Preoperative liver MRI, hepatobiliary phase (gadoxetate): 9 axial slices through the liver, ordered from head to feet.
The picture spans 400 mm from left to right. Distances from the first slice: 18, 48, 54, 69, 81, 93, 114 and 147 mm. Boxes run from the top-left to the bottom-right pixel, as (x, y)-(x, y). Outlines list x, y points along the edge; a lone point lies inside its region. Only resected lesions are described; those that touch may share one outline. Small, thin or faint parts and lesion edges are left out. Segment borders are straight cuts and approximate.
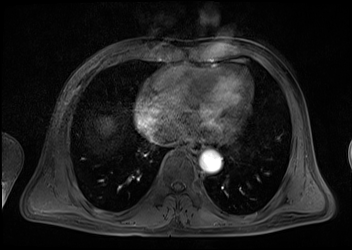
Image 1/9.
Seen here: segment VIII.
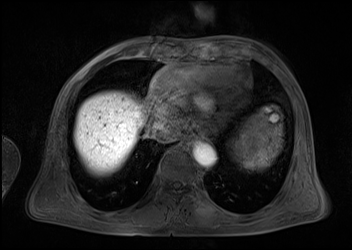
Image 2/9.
Seen here: segments IV, VII and VIII.
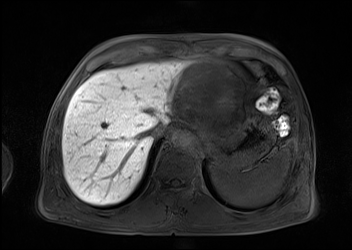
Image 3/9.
Seen here: segments I, II, IV, VII and VIII. Focal liver lesion at (172, 58)-(244, 130), in segment II, longest diameter 93 mm here, hypointense to the surrounding liver.
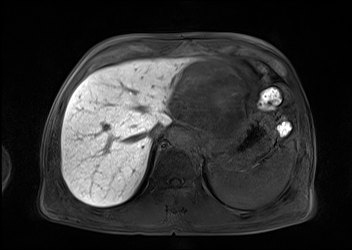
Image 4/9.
Seen here: segments I, II, IV, VII and VIII. Focal liver lesion at (166, 57)-(250, 133), in segment II, longest diameter 100 mm here, hypointense relative to the liver.
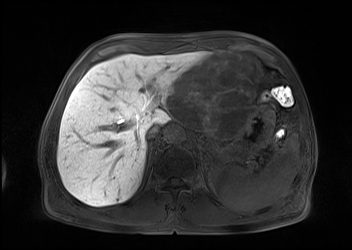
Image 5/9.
Seen here: segments I, II, IV, VII and VIII. Focal liver lesion at (163, 51)-(253, 139), located in segment II, 111 mm across on this slice, hypointense to the surrounding liver.
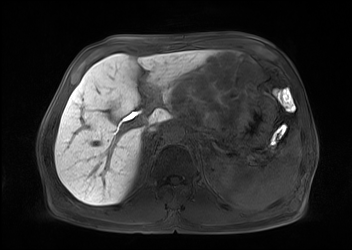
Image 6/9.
Seen here: segments I, III, IV, VII and VIII. Focal liver lesion at (164, 50)-(269, 134), located in segment III, longest diameter 121 mm here, hypointense relative to the liver.
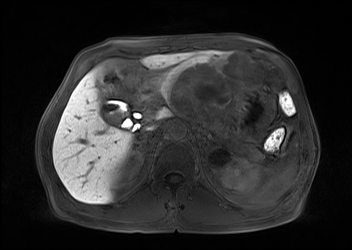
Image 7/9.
Seen here: segments I, III, IV, V and VI. Focal liver lesion at (166, 51)-(262, 123), located in segment III, 114 mm across on this slice, darker than the surrounding parenchyma.
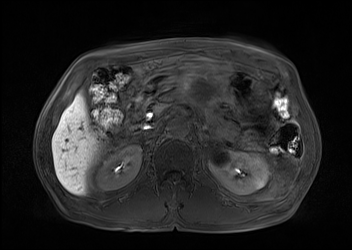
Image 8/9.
Seen here: segments III, V and VI. Focal liver lesion at (182, 73)-(217, 99), lying in segment III, measuring 42 mm on this slice.
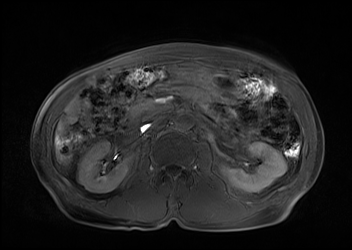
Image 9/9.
Seen here: the liver.
Impression: focal liver lesion in segments II and III, up to 121 mm across; later resected. Histology of the resected specimen: hepatocellular carcinoma.